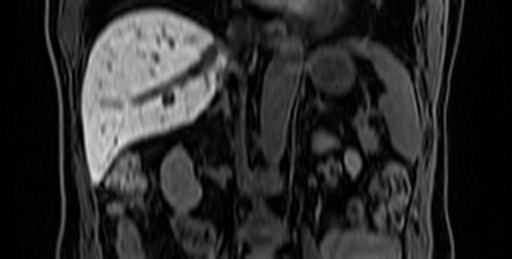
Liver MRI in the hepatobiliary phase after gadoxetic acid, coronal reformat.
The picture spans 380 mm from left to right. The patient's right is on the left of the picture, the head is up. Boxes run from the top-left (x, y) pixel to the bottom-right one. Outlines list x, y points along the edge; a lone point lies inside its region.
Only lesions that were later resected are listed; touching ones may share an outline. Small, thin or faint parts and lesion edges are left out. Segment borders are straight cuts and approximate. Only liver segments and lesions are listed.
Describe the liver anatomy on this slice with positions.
Segment VI (right posterior section, inferior) occupies (82, 81) to (215, 177). Segment VII (right posterior section, superior) lies at (86, 8) to (223, 80).
No lesion that was later resected is cut by this slice.